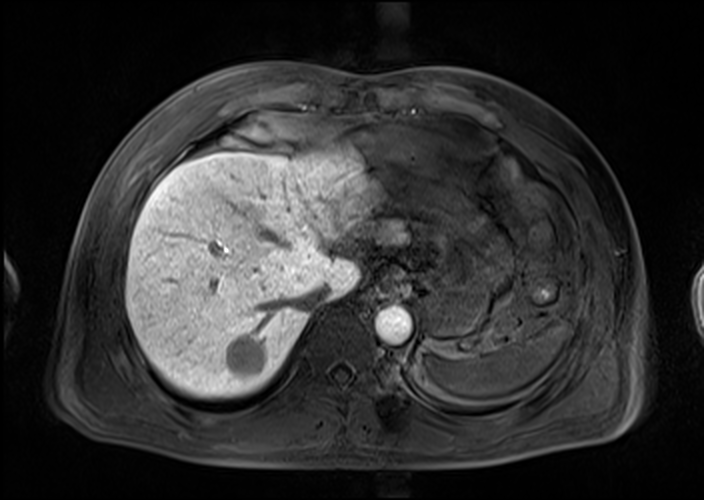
Gd-EOB-DTPA MRI, hepatobiliary phase, before liver resection, axial slice.
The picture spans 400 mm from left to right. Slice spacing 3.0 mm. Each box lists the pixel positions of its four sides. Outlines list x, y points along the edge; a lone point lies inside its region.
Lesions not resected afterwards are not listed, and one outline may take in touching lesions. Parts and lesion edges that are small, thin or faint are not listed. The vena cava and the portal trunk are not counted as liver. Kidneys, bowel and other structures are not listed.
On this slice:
- Liver: outline (336, 150) (357, 154) (365, 177) (377, 192) (377, 199) (359, 223) (323, 244) (328, 258) (345, 258) (357, 266) (357, 283) (339, 297) (330, 297) (327, 285) (316, 285) (287, 302) (307, 319) (281, 365) (257, 389) (229, 397) (202, 397) (176, 387) (142, 349) (126, 305) (130, 244) (152, 192) (178, 166) (210, 154) (245, 152) (293, 160)
- Spleen: outline (548, 332) (557, 338) (551, 361) (519, 385) (494, 389) (493, 393) (458, 393) (457, 389) (444, 385) (428, 365) (430, 356) (447, 358) (448, 362) (489, 358) (498, 350) (523, 348) (530, 340) (543, 338)
- Liver lesion: outline (240, 334) (251, 334) (267, 348) (267, 359) (259, 375) (234, 377) (228, 369) (226, 344); longest diameter 26 mm here; darker than the surrounding parenchyma